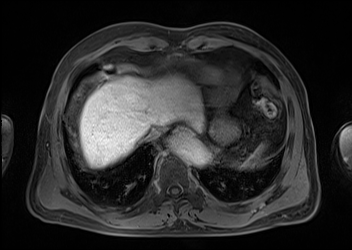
Gd-EOB-DTPA MRI, hepatobiliary phase, before liver resection: 6 axial images, cranial to caudal.
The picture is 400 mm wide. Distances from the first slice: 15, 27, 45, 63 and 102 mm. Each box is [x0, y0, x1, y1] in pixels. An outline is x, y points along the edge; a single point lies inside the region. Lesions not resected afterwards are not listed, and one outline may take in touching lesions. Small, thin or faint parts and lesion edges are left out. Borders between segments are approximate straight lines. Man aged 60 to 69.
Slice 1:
Seen here: segments II, IV, VII and VIII.
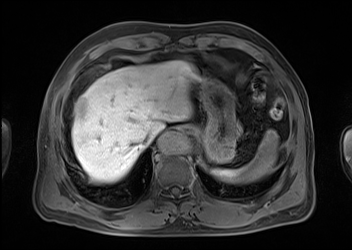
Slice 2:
Seen here: segments I, II, IV, VII and VIII. Lesion at [74, 96, 89, 122], located in segment VIII with extension into segment IV, measuring 31 mm on this slice, darker than the surrounding parenchyma.
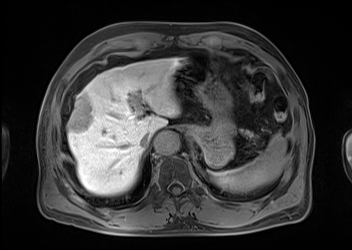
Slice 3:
Seen here: segments I, III, IV, VII and VIII. Lesion at [67, 91, 93, 133], in segment VIII, extending into segment IV, longest diameter 52 mm here, darker than the surrounding parenchyma.
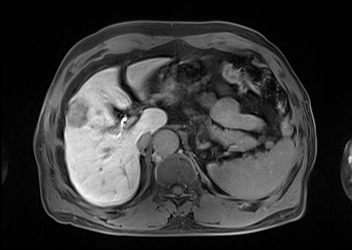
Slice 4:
Seen here: segments I, III, IV, V and VI. Lesion at [67, 97, 87, 127], in segment V, measuring 36 mm on this slice, hypointense to the surrounding liver.
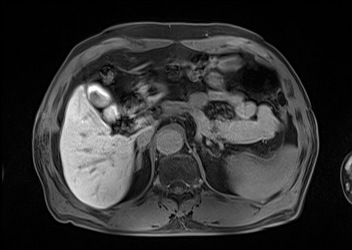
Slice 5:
Seen here: segments V and VI.
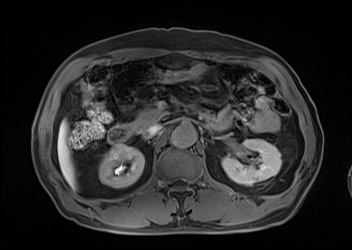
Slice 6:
Seen here: the liver.
Impression: lesion in segments IV, V and VIII, up to 52 mm across; later resected. Histology of the resected specimen: hepatocellular carcinoma. Non-tumoral liver on pathology: fibrosis or cirrhosis.